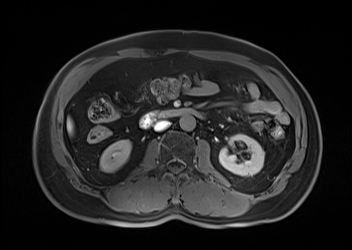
Preoperative liver MRI, hepatobiliary phase (gadoxetate), transverse slice.
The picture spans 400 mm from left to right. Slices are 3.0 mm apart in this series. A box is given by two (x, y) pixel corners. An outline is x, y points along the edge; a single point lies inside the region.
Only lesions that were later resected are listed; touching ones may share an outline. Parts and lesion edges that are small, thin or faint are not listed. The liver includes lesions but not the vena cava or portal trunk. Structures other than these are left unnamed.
Liver: (67, 118)-(73, 135). The right paraspinal musculature lies at (106, 177)-(171, 210). Left paraspinal musculature: (179, 179)-(246, 215).
This slice passes through no resected lesion.